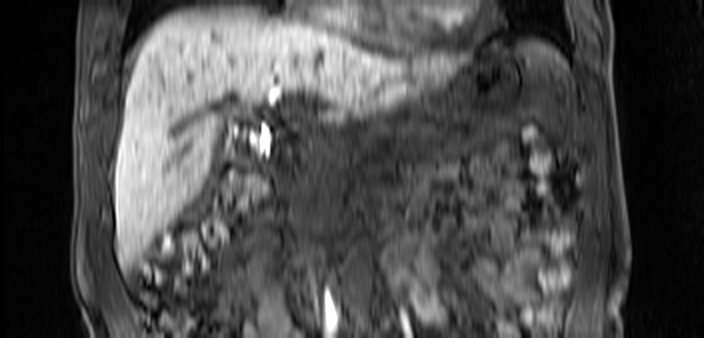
Liver MRI in the hepatobiliary phase after gadoxetic acid, coronal reformat.
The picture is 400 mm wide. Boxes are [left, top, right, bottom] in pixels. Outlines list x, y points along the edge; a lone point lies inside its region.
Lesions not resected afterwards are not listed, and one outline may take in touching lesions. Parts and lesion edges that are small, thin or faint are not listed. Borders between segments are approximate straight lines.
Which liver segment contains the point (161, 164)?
Couinaud segment V.
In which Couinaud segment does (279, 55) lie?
Couinaud segment IV.
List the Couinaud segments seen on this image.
Couinaud segments I, II, III, IV, V and VIII.